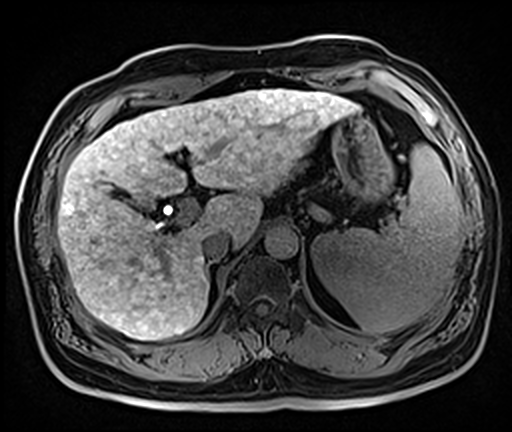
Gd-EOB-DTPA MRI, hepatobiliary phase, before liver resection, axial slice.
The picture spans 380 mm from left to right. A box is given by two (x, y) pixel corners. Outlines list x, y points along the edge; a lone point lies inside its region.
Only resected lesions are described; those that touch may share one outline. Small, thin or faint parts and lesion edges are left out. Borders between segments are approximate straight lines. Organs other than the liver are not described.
Segment I (caudate lobe) is seen at outline (220, 194) (249, 194) (261, 202) (259, 221) (247, 241) (236, 243) (227, 231) (216, 231) (204, 237) (198, 229) (198, 222) (208, 202). Segment III (left lateral section, inferior): outline (248, 90) (323, 92) (349, 100) (357, 109) (320, 127) (307, 140) (293, 167) (269, 191) (252, 195) (231, 187) (204, 185) (194, 175) (194, 154) (187, 145) (180, 147) (178, 143) (168, 108). Segment IV (left medial section) is seen at outline (156, 110) (169, 112) (175, 130) (179, 147) (168, 151) (163, 157) (170, 166) (185, 176) (185, 185) (181, 191) (169, 195) (132, 193) (113, 181) (96, 179) (72, 167) (78, 154) (102, 134) (122, 122). Segment V (right anterior section, inferior) is seen at outline (70, 168) (95, 178) (112, 200) (153, 222) (160, 238) (173, 238) (197, 226) (203, 236) (199, 249) (70, 269) (58, 235) (60, 202). Segment VI (right posterior section, inferior): outline (192, 250) (201, 250) (203, 258) (203, 275) (207, 282) (207, 303) (203, 315) (195, 325) (185, 331) (159, 339) (130, 337) (96, 317) (82, 303) (70, 273) (70, 270) (163, 258).